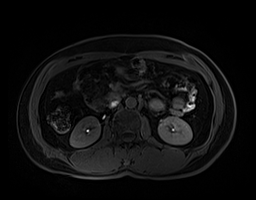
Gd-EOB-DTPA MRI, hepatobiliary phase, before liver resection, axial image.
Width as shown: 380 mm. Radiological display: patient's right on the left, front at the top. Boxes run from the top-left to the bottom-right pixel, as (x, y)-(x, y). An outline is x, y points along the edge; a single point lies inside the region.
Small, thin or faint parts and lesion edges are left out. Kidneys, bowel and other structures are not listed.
{"right paraspinal muscle group (erector spinae)": "(70, 147)-(126, 172)", "left paraspinal muscle group (erector spinae)": "(131, 147)-(184, 172)"}